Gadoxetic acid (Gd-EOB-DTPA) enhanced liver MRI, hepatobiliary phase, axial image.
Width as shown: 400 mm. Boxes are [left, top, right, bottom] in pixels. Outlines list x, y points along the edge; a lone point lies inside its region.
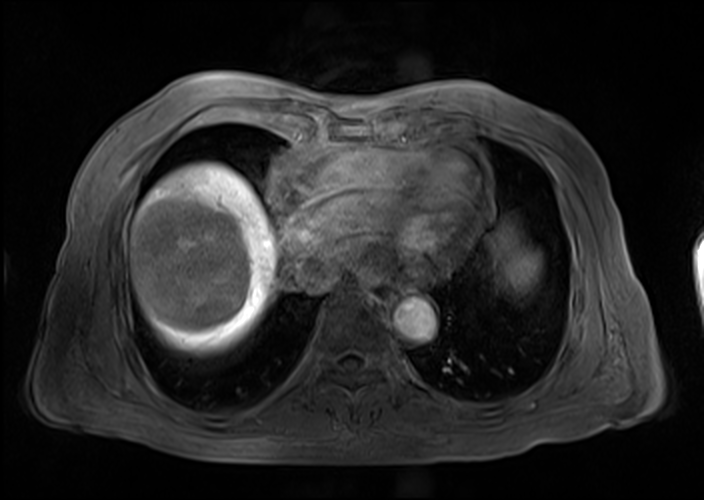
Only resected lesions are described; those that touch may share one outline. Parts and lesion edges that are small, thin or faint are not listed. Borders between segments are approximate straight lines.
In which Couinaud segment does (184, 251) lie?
S8.
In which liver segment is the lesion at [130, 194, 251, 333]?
S8, partly also S7.
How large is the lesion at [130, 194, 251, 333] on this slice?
About 82 mm.
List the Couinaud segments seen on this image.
S4, S7 and S8.
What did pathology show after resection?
Hepatocellular carcinoma.